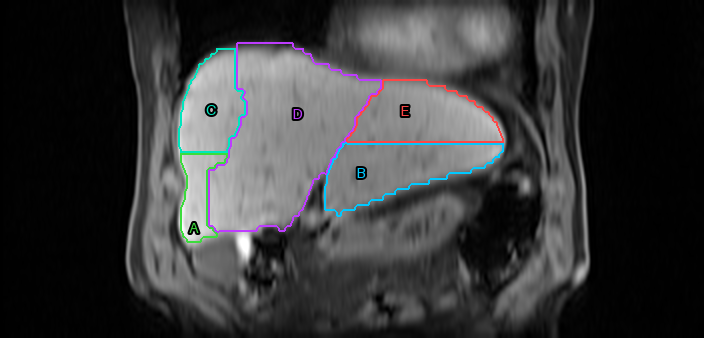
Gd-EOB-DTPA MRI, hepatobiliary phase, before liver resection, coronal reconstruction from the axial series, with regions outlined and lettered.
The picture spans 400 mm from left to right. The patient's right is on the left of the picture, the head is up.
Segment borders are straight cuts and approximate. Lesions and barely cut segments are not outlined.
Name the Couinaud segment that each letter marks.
A: segment V (right anterior section, inferior)
B: segment III (left lateral section, inferior)
C: segment VIII (right anterior section, superior)
D: segment IV (left medial section)
E: segment II (left lateral section, superior)